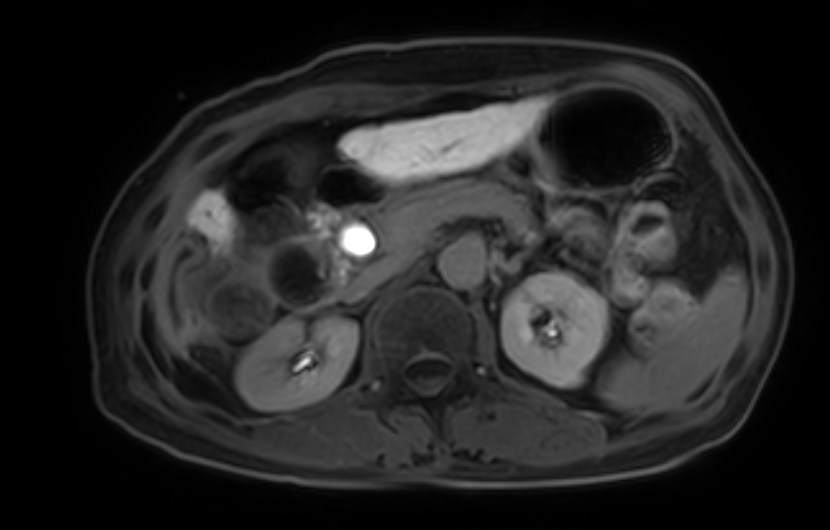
Preoperative liver MRI, hepatobiliary phase (gadoxetate), transverse slice.
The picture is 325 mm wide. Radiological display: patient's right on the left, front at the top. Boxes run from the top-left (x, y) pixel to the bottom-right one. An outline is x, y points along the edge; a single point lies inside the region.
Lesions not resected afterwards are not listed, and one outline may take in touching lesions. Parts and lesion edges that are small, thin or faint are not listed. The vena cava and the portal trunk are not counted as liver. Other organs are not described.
The liver is seen at outline 529,100 543,104 530,129 510,147 466,168 392,178 369,170 341,146 343,138 358,129. The spleen lies at outline 732,267 747,274 741,321 730,348 703,383 663,402 622,404 607,398 603,390 608,374 622,361 644,361 661,341 687,326 704,305 715,279. Right paraspinal musculature: outline 334,411 365,411 386,429 391,413 419,417 431,437 416,458 408,458 399,468 384,466 388,456 383,451 365,466 352,467 294,461 251,441 255,430 293,428. Left paraspinal musculature: outline 495,408 517,408 549,426 586,419 602,425 606,439 582,456 555,463 514,463 499,457 485,463 481,447 473,455 457,447 453,419 472,409 473,419 482,410 492,422 497,417. The hepatic lesion occupies outline 182,224 207,237 212,260 186,275 186,293 202,329 186,345 175,346 152,317 151,262 163,236, longest diameter 48 mm here.